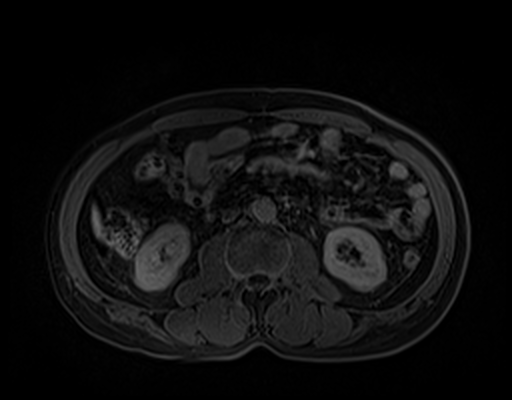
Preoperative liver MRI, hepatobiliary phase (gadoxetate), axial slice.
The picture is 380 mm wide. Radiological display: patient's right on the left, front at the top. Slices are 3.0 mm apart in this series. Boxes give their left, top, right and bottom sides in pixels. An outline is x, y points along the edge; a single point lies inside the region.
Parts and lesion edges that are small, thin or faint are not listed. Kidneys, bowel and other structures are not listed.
The right paraspinal musculature is seen at left=164, top=296, right=249, bottom=345. The left paraspinal musculature lies at left=266, top=298, right=351, bottom=347.